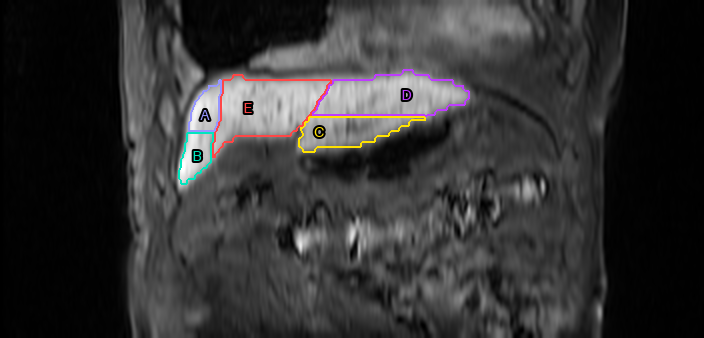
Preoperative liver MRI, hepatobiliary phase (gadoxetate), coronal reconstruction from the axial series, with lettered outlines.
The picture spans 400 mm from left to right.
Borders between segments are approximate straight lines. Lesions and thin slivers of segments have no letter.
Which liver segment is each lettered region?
A: segment VIII
B: segment V
C: segment III
D: segment II
E: segment IV